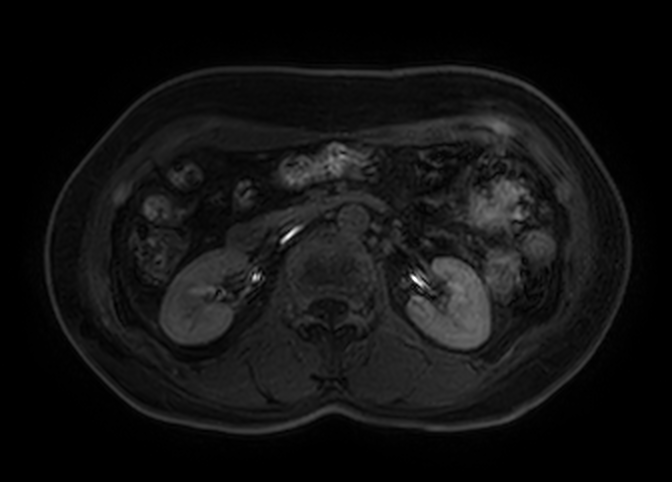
Hepatobiliary-phase MRI of the liver with Gd-EOB-DTPA, transverse slice.
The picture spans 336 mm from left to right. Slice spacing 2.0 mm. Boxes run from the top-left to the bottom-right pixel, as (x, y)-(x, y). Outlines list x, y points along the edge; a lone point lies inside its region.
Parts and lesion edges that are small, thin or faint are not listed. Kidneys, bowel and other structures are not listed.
The right paraspinal musculature is seen at outline (282, 342) (309, 344) (319, 354) (319, 375) (309, 376) (317, 389) (303, 399) (240, 405) (200, 383) (213, 378) (236, 358) (247, 364) (262, 348) (267, 350). The left paraspinal musculature occupies outline (382, 338) (469, 368) (473, 379) (467, 391) (437, 405) (416, 405) (402, 399) (399, 403) (403, 407) (382, 409) (360, 403) (354, 395) (356, 384) (346, 377) (346, 368) (354, 360) (369, 368) (374, 346).